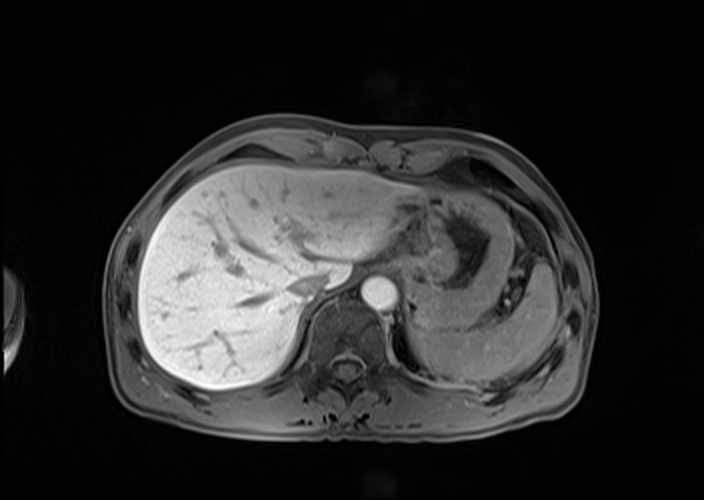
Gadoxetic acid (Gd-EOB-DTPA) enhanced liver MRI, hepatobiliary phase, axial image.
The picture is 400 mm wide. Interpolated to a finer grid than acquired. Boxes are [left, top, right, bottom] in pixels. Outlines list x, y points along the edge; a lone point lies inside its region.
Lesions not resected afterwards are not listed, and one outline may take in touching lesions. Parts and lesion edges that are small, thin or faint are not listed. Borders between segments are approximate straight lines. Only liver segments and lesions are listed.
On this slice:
- Couinaud segment I: [298, 260, 353, 287]
- Couinaud segment II: [308, 170, 417, 261]
- Couinaud segment IV: outline 250,164 285,164 311,170 307,188 307,257 297,266 301,277 180,199 198,180 214,172
- Couinaud segment VII: outline 292,288 295,288 296,296 303,298 303,309 297,318 291,349 279,369 257,381 225,389 196,387 162,367 144,345 144,338
- Couinaud segment VIII: outline 178,198 297,274 301,278 297,285 142,337 138,321 140,266 156,226